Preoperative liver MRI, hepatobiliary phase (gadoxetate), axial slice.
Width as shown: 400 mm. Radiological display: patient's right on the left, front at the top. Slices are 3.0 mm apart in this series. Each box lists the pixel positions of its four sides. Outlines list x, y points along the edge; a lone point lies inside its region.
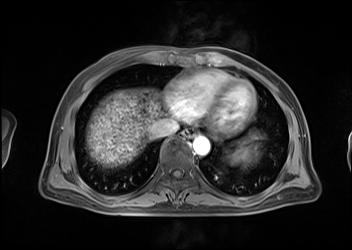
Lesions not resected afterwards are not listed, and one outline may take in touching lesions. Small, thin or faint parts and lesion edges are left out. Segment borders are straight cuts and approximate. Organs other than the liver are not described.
Segment IV (left medial section): outline (130, 89) (149, 89) (159, 96) (159, 106) (157, 107) (156, 115) (151, 122) (144, 126) (100, 101) (101, 98) (111, 93). Segment VII (right posterior section, superior) is seen at outline (141, 141) (134, 158) (124, 162) (115, 168) (104, 168) (92, 157). Segment VIII (right anterior section, superior) is seen at outline (99, 102) (145, 127) (145, 136) (140, 141) (92, 156) (90, 150) (88, 149) (88, 132).